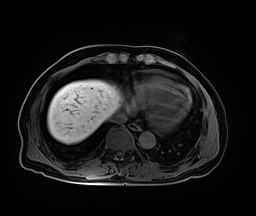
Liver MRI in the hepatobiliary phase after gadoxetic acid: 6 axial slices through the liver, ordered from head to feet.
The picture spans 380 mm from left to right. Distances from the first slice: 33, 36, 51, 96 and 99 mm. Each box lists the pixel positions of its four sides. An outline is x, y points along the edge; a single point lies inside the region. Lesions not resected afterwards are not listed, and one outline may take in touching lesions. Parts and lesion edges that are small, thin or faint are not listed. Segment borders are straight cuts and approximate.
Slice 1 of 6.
Shows segments 2, 4, 7 and 8.
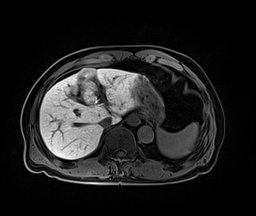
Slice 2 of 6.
Shows segments 1, 3, 4, 7 and 8. Lesion at left=79, top=68, right=96, bottom=77, lying in segment 4, measuring 26 mm on this slice.
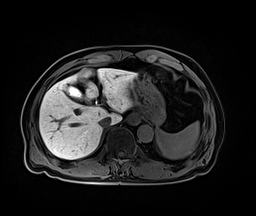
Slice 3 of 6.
Shows segments 1, 3, 4, 7 and 8. Lesion at left=78, top=68, right=93, bottom=77, located in segment 4, longest diameter 25 mm here.
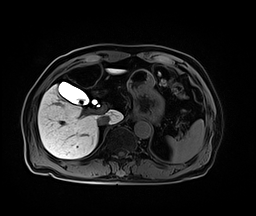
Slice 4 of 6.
Shows segments 1, 3, 5 and 6.
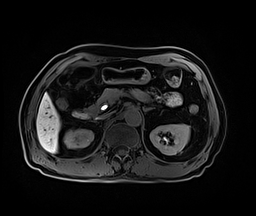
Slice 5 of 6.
Shows the liver.
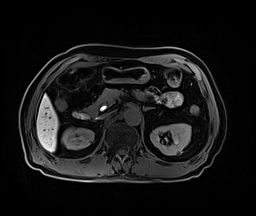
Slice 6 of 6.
Shows the liver.
Summary: lesion in segment 4, up to 26 mm across; later resected.